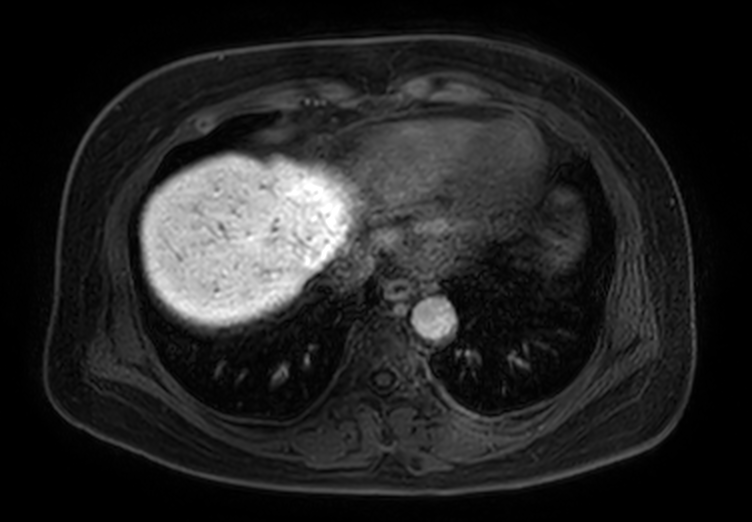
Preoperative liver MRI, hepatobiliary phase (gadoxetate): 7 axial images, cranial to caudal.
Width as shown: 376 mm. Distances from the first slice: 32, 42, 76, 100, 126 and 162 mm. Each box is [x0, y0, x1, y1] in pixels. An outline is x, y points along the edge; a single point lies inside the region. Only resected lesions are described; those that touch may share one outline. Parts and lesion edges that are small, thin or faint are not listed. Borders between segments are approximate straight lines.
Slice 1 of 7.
Cuts S4, S7 and S8.
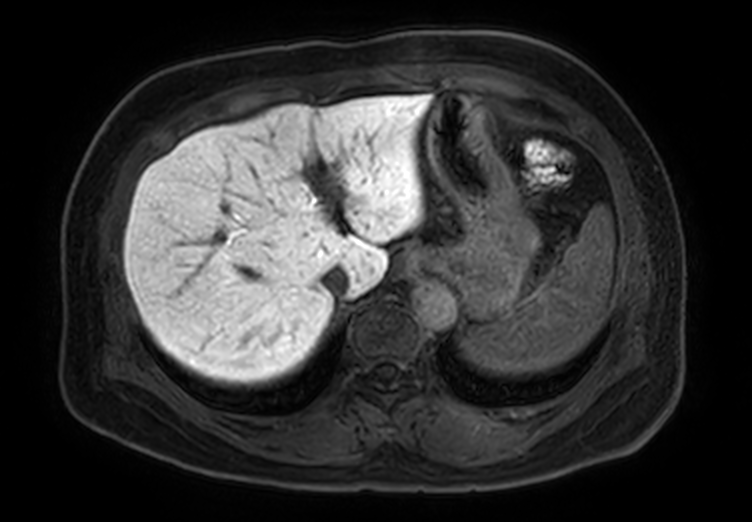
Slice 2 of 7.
Cuts S1, S3, S4, S7 and S8.
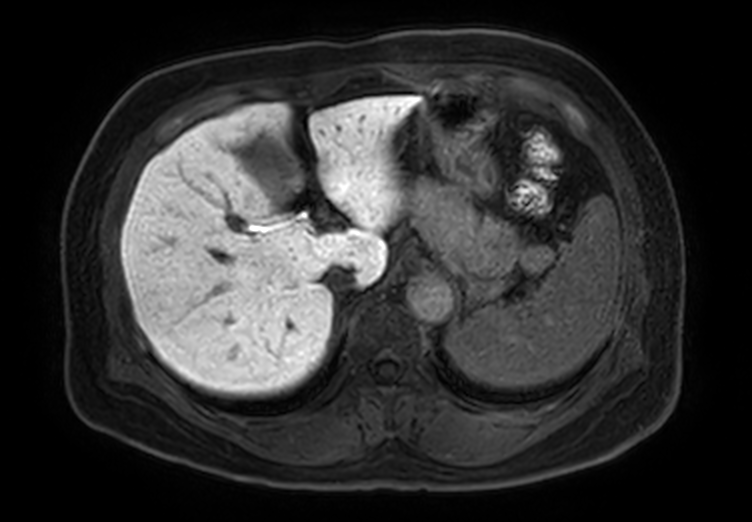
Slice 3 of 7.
Cuts S1, S3, S4, S7 and S8.
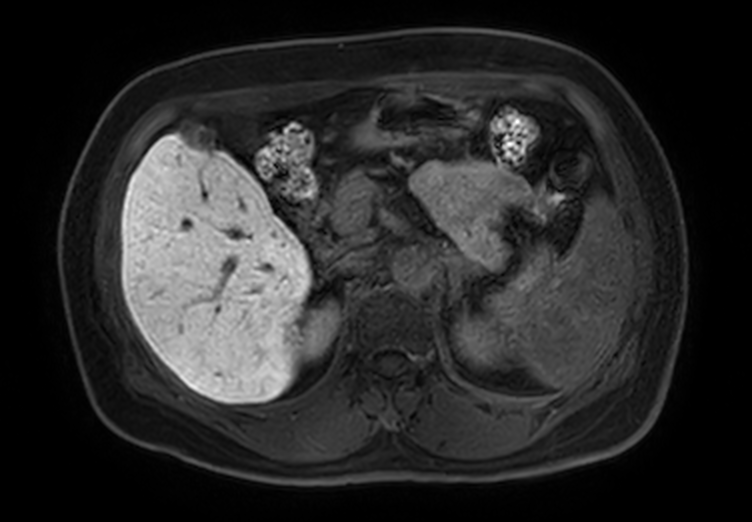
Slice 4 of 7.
Cuts S5 and S6. Liver lesion at [180, 120, 223, 151], lying in S5, measuring 24 mm on this slice, hypointense to the surrounding liver.
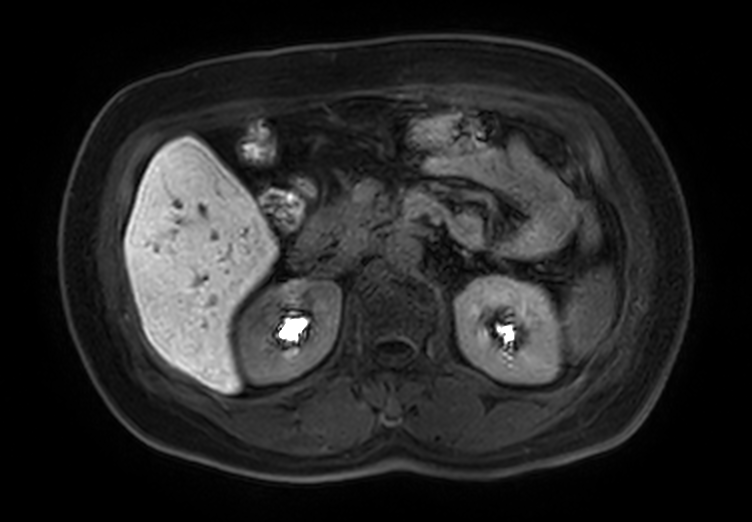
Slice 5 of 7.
Cuts S5 and S6.
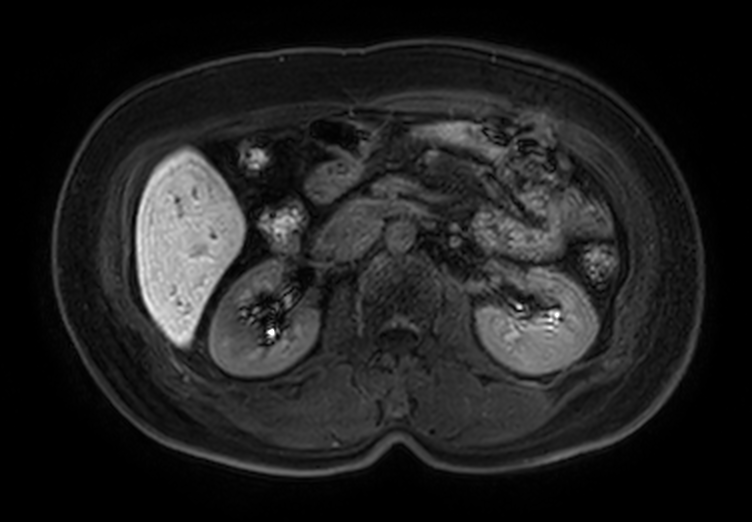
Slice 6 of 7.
Cuts S5 and S6.
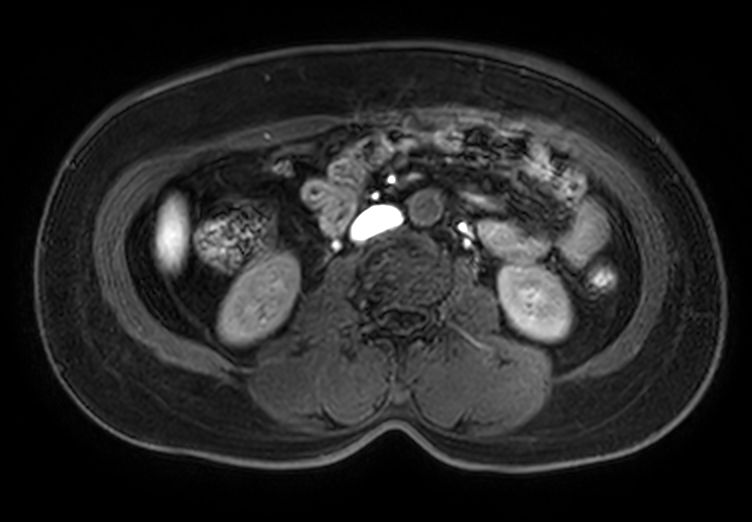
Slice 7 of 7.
Cuts the liver.
Impression: liver lesion in S5, up to 24 mm across; later resected. Pathology result on record: hepatocellular carcinoma.